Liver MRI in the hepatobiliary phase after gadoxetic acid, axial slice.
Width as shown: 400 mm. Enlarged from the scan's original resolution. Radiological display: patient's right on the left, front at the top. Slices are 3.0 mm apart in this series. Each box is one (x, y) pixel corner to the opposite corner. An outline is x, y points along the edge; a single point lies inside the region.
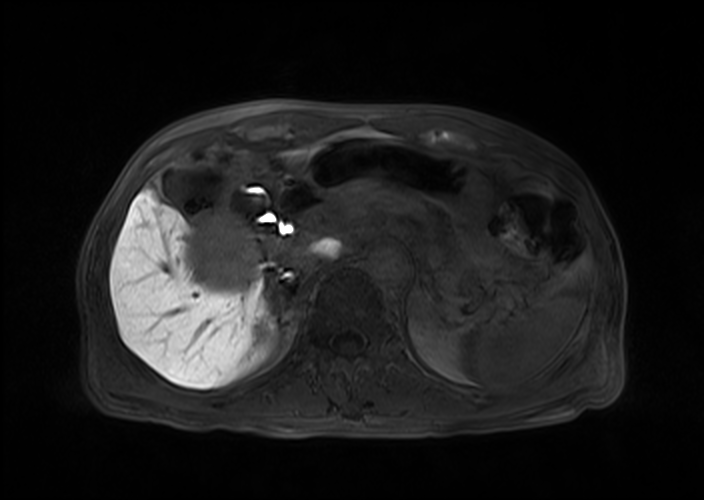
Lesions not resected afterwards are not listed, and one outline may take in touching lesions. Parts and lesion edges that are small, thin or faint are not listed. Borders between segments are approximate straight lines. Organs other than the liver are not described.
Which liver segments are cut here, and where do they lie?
S1 occupies outline 320,238 335,238 341,242 339,255 335,259 332,259 327,255 322,255 321,253 318,253 312,249 312,244. S5 is seen at outline 144,190 151,190 188,226 197,226 208,214 237,212 255,232 265,254 265,283 110,287 110,262 118,234 134,200. S6 occupies outline 234,284 265,284 263,301 273,324 273,347 269,355 241,379 211,389 184,387 154,371 122,341 110,288. The lesion lies at (178, 212) to (263, 293), located in S5, 49 mm across on this slice, hypointense to the surrounding liver.